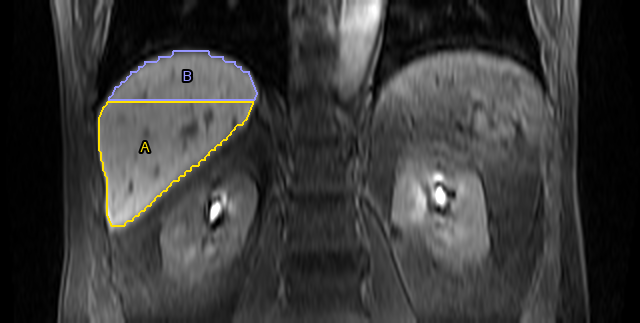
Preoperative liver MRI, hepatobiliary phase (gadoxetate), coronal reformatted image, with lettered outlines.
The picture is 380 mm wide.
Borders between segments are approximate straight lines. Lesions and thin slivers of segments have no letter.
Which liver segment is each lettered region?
A: segment VI (right posterior section, inferior)
B: segment VII (right posterior section, superior)